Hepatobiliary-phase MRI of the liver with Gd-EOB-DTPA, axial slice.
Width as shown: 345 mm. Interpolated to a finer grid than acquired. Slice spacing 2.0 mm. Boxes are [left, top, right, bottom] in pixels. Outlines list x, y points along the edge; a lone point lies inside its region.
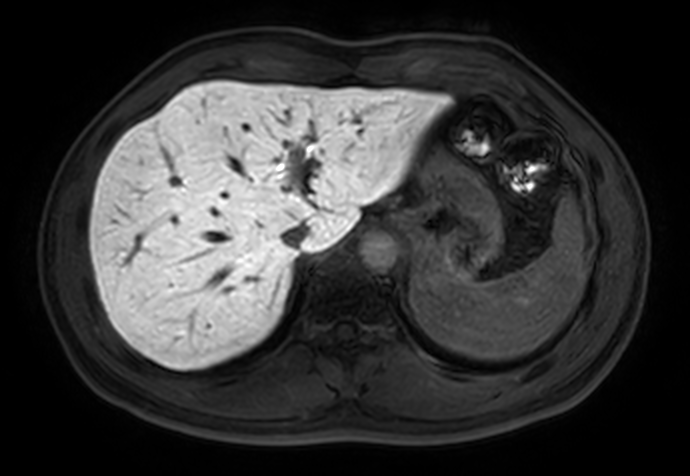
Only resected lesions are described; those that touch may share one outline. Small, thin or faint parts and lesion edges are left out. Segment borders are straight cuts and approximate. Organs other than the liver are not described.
Segment I (caudate lobe): outline 296,196 321,196 353,204 359,208 359,219 329,247 321,251 306,251 302,242 308,230 305,225 292,221 288,209. Segment II (left lateral section, superior) lies at outline 302,88 411,90 445,96 447,103 419,134 399,181 377,199 358,207 333,197 312,195 318,162 308,155 310,140 302,115. Segment IV (left medial section) is seen at outline 222,80 301,88 305,137 301,145 289,150 285,162 287,189 297,194 291,198 289,207 168,105 190,86. Segment VII (right posterior section, superior) is seen at outline 242,236 281,236 283,243 295,252 283,309 275,325 257,343 203,367 178,369 148,357 114,327 100,295 90,246. Segment VIII (right anterior section, superior) occupies outline 166,106 285,206 293,225 281,235 90,245 94,190 110,152 128,130 153,118.
No lesion that was later resected is cut by this slice.